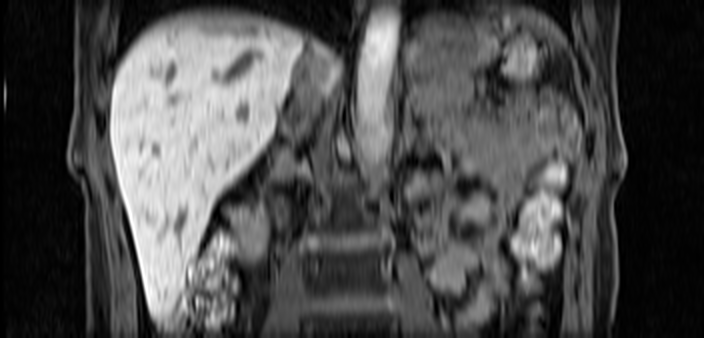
Gd-EOB-DTPA MRI, hepatobiliary phase, before liver resection, coronal reformat.
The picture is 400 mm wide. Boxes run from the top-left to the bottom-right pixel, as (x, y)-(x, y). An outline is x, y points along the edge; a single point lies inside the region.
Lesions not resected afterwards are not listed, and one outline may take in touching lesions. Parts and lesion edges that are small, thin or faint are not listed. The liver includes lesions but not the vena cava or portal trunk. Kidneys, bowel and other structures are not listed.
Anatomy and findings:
- Liver: outline (178, 11) (247, 11) (257, 21) (278, 21) (289, 32) (300, 32) (303, 40) (301, 61) (289, 75) (285, 104) (275, 112) (275, 135) (247, 172) (221, 191) (217, 204) (211, 207) (195, 257) (185, 265) (185, 283) (175, 310) (166, 321) (153, 321) (120, 194) (110, 141) (110, 112) (114, 80) (128, 48) (163, 16) (176, 16)
- Liver lesion: outline (311, 74) (318, 74) (321, 79) (330, 79) (331, 80) (331, 83) (325, 83) (323, 85) (323, 89) (325, 91) (325, 93) (324, 93) (323, 89) (318, 88) (318, 85) (316, 83) (308, 83) (308, 80) and outline (311, 58) (332, 58) (335, 64) (335, 67) (334, 68) (317, 68) (316, 64) (314, 62) (310, 61); 15 mm across on this slice (largest piece); darker than the surrounding parenchyma